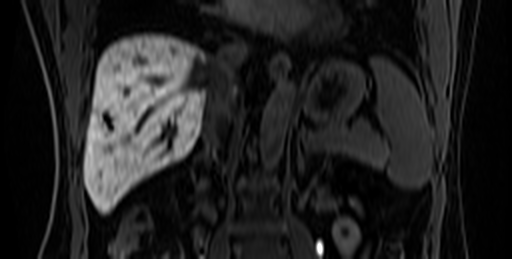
Hepatobiliary-phase MRI of the liver with Gd-EOB-DTPA, coronal reformatted image.
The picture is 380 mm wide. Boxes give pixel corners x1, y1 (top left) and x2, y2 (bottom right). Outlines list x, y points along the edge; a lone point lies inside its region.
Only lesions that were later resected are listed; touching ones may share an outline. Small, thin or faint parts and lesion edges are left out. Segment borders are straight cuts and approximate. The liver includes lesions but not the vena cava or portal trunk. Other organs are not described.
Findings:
- Liver: x1=84 y1=32 x2=205 y2=213
- Spleen: x1=368 y1=57 x2=431 y2=189
- Liver lesion: x1=96 y1=113 x2=117 y2=133; located in segment V; 19 mm across on this slice; hypointense relative to the liver